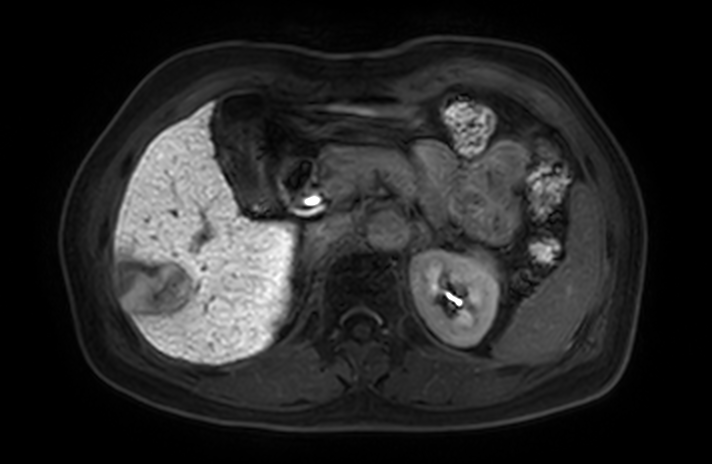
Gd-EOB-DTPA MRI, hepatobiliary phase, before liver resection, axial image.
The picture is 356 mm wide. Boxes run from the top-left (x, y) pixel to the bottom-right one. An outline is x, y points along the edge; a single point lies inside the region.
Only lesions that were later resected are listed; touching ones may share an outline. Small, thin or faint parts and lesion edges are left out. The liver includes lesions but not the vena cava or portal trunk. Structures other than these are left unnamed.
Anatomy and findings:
- Liver: (114, 106) to (291, 363)
- Spleen: outline 574,184 583,184 595,196 601,224 595,293 555,351 541,359 508,363 496,357 502,330 566,263
- Right paraspinal muscle group: (214, 346) to (353, 403)
- Left paraspinal muscle group: (430, 381)
- Focal liver lesion: (116, 262) to (191, 315); measuring 39 mm on this slice; darker than the surrounding parenchyma